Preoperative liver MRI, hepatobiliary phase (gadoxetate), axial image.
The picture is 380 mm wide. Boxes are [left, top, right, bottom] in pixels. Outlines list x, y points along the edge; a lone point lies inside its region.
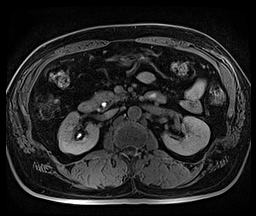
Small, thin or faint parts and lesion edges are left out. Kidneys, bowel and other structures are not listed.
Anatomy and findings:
- Right paraspinal musculature: outline 105,159 109,160 113,168 117,165 118,161 126,164 127,173 121,178 119,185 88,186 77,181 71,175 72,169 80,164 85,163 88,167 91,161
- Left paraspinal musculature: outline 153,159 163,163 168,169 170,165 180,165 189,171 189,175 182,182 168,188 154,183 145,184 135,171 135,164 144,160 146,163 142,166 146,168